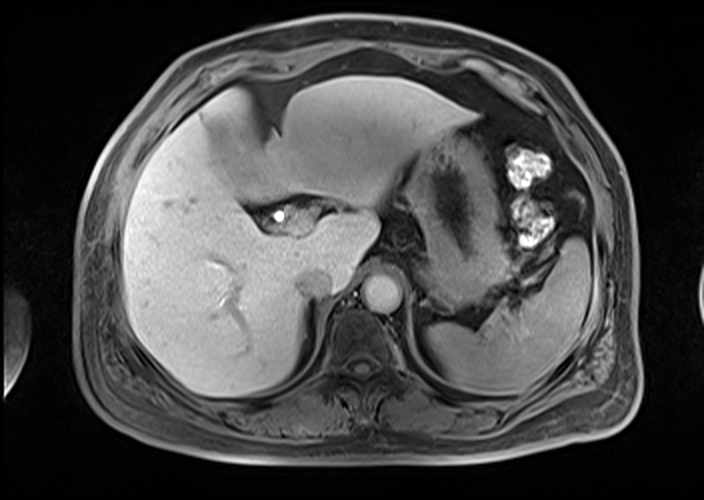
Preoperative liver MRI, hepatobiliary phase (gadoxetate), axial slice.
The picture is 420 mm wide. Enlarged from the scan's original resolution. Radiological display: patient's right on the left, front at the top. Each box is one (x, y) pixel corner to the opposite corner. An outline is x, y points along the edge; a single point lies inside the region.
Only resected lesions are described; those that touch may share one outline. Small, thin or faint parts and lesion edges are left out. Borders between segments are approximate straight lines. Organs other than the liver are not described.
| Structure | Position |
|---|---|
| Couinaud segment I | (338, 243) |
| Couinaud segment III | (347, 138) |
| Couinaud segment IV | (238, 99) |
| Couinaud segment V | (184, 229) |
| Couinaud segment VI | (233, 340) |